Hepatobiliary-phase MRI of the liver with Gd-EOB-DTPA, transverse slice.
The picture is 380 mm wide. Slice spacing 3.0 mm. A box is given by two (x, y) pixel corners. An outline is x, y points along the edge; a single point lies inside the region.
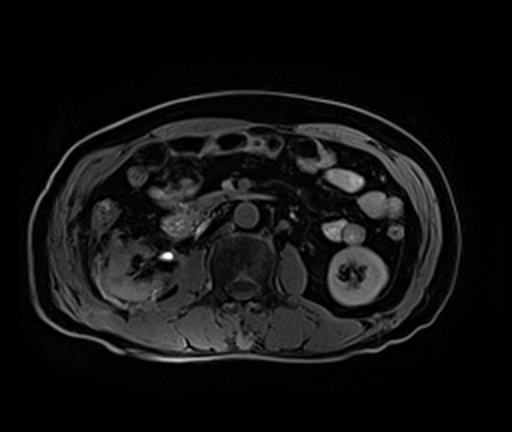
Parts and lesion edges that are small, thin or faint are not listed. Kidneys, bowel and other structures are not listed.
The right paraspinal muscle group is seen at outline (196, 306) (209, 306) (212, 312) (227, 312) (230, 316) (235, 316) (237, 329) (227, 341) (215, 349) (166, 347) (130, 333) (130, 320) (142, 312) (156, 308) (181, 310). The left paraspinal muscle group is seen at outline (276, 308) (305, 310) (328, 320) (355, 320) (361, 326) (361, 331) (351, 341) (342, 341) (319, 351) (304, 351) (301, 347) (270, 349) (258, 332) (254, 331) (250, 318) (258, 312).